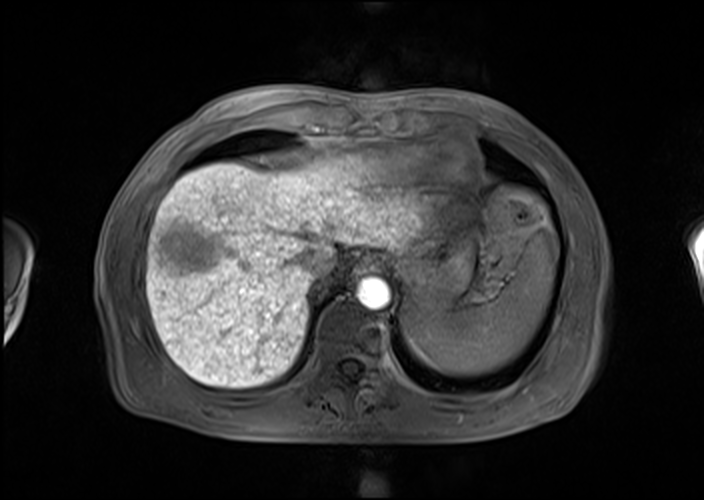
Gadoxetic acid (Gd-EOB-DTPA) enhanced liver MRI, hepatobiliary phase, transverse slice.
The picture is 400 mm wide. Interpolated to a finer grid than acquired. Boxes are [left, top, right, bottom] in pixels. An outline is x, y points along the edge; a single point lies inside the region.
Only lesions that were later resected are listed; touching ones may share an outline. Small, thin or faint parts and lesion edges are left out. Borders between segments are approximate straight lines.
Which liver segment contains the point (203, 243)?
Couinaud segment VIII.
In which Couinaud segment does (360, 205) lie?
Couinaud segment II.
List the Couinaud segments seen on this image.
Couinaud segments II, IV, VII and VIII.
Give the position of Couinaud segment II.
Outline 340,156 377,160 387,170 396,188 421,202 421,225 403,245 388,247 324,239 314,164.
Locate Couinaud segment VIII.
Outline 186,174 295,234 305,243 289,267 154,317 146,291 150,236 164,198.
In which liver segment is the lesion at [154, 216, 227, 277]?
Couinaud segment VIII.
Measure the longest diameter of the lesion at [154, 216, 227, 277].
About 42 mm.
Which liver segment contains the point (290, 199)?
Couinaud segment IV.